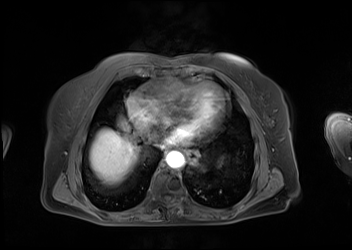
Hepatobiliary-phase MRI of the liver with Gd-EOB-DTPA: 8 axial images, cranial to caudal.
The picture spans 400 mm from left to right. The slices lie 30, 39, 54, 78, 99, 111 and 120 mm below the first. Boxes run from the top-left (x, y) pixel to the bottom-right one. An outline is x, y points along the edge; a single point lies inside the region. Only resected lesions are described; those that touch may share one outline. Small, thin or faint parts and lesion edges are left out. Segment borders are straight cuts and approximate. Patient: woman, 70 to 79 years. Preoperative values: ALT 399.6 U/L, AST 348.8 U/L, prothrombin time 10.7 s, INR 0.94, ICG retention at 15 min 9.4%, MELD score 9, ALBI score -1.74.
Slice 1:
Seen here: segments VII and VIII.
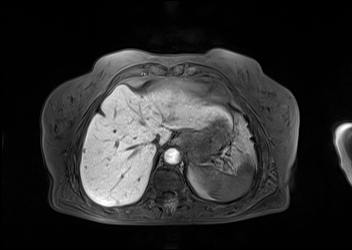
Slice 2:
Seen here: segments I, II, IV, VII and VIII.
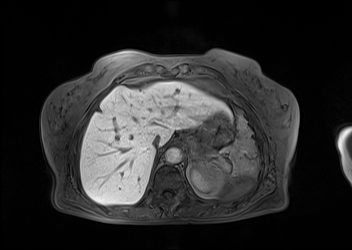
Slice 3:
Seen here: segments I, II, IV, VII and VIII.
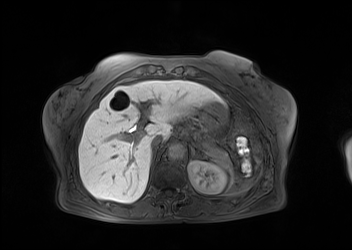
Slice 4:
Seen here: segments I, III, IV, VII and VIII.
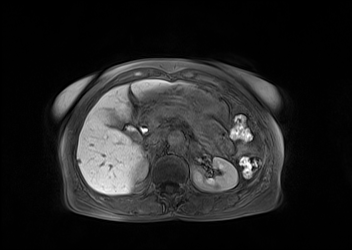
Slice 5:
Seen here: segments III, IV, V and VI.
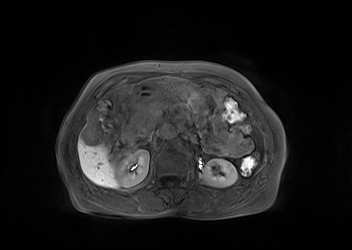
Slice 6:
Seen here: the liver. Hepatic lesion at (80, 123) to (101, 146), longest diameter 28 mm here, hypointense relative to the liver.
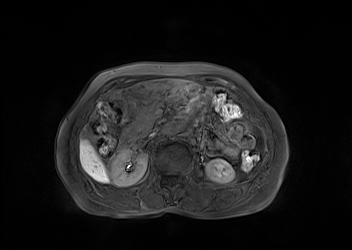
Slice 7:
Seen here: the liver. Hepatic lesion at (80, 124) to (92, 138), longest diameter 19 mm here, hypointense relative to the liver.
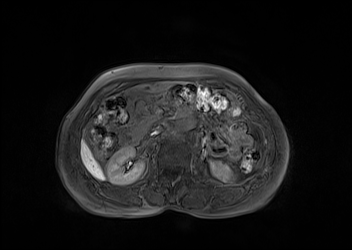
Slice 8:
Seen here: the liver.
Summary: hepatic lesion, up to 28 mm across; later resected. Pathology result on record: hepatocellular carcinoma. Non-tumoral liver on pathology: fibrosis or cirrhosis.
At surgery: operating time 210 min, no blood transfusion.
No post-hepatectomy liver failure of grade B or C was recorded.